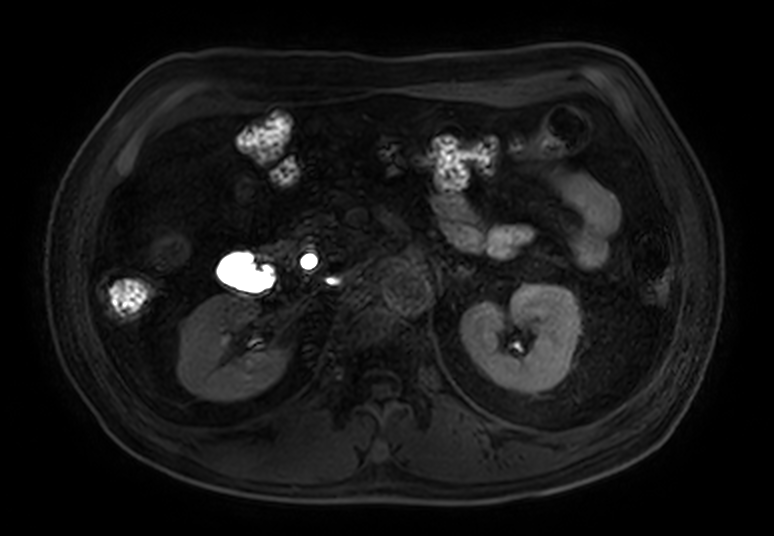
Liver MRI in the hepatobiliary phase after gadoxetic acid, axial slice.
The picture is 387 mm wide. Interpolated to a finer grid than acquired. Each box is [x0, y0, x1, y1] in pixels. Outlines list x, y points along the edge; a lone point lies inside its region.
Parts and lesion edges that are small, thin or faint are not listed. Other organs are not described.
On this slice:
- Right paraspinal muscle group (erector spinae): [208, 406, 373, 481]
- Left paraspinal muscle group (erector spinae): [388, 394, 555, 477]